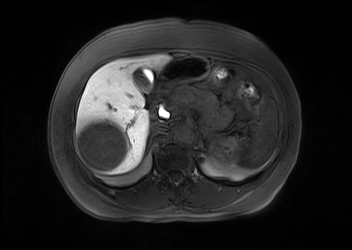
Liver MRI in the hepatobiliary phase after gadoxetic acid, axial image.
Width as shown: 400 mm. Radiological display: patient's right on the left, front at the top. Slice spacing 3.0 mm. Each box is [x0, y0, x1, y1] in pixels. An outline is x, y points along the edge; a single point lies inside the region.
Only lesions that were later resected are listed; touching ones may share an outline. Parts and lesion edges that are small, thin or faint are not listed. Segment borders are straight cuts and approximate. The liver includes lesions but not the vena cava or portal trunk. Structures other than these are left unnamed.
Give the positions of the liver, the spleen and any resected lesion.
The liver occupies [76, 56, 169, 173]. The spleen lies at outline 270,99 274,100 277,109 276,142 266,159 260,163 248,164 245,161 245,156 249,152 252,141 262,123 267,111 267,102. The hepatic lesion lies at [77, 120, 127, 171], in Couinaud segment VI, longest diameter 60 mm here, darker than the surrounding parenchyma.